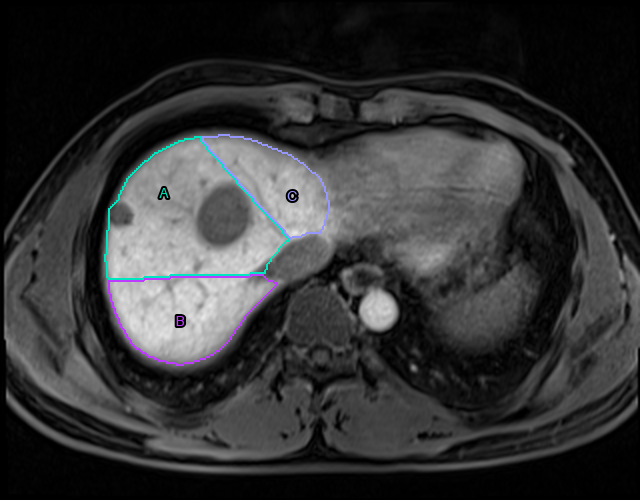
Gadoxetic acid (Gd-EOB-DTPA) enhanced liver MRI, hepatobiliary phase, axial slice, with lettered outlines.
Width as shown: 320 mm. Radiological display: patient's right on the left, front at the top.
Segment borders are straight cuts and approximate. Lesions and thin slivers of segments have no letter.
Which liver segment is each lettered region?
A: Couinaud segment VIII
B: Couinaud segment VII
C: Couinaud segment IV